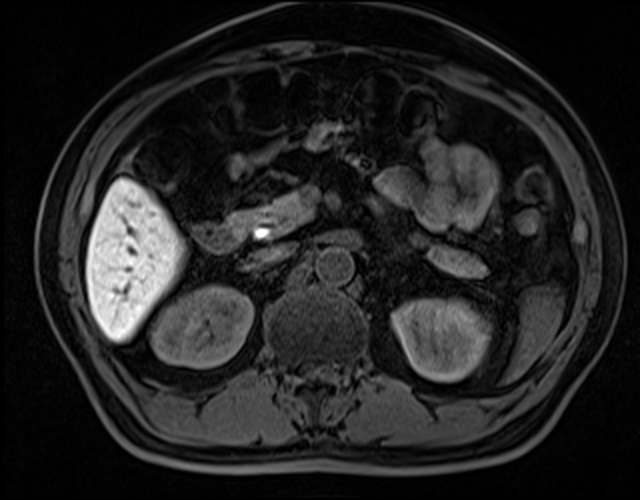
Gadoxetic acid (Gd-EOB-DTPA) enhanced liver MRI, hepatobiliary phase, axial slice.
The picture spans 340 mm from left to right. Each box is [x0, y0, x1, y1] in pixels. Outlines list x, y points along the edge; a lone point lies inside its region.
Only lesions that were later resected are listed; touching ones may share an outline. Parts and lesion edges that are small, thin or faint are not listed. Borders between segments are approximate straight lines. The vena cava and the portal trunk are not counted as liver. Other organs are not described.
Liver: outline 120,176 129,176 155,196 187,250 183,273 127,343 114,343 104,335 94,319 86,289 90,232 110,184. The spleen lies at outline 550,284 557,284 561,288 559,325 547,340 547,345 543,346 541,353 523,373 515,379 502,381 520,347 526,292 530,288 535,290. The right paraspinal muscle group (erector spinae) occupies outline 244,376 275,382 307,402 309,423 300,427 291,418 297,432 291,443 264,445 259,437 253,443 206,443 170,433 150,419 148,404 156,394 173,392 191,400 197,416 218,390. The left paraspinal muscle group (erector spinae) is seen at outline 374,378 403,382 432,418 438,417 440,404 465,404 481,410 483,423 463,437 429,443 384,445 379,435 356,443 346,435 343,419 333,425 324,421 324,404 332,394.
No lesion that was later resected is cut by this slice.